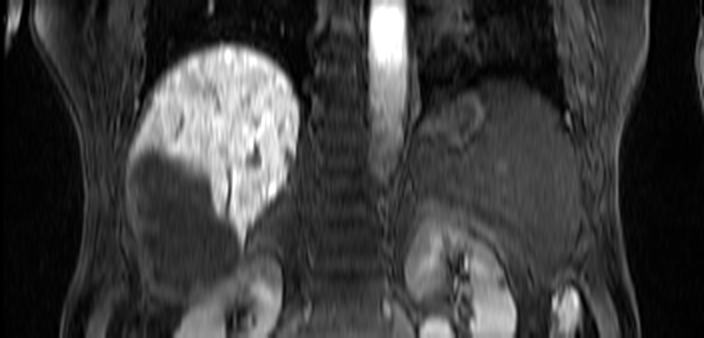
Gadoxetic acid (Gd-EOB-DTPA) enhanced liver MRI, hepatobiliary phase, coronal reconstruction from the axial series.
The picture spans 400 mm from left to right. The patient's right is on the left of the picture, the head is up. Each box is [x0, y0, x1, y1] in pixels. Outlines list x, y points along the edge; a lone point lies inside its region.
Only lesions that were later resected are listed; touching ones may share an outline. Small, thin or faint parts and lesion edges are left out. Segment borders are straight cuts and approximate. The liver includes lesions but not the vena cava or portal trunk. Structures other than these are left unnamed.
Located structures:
- Liver: [126, 42, 299, 300]
- Spleen: [454, 90, 577, 258]
- Lesion: [128, 143, 243, 300]; located in segment VI; measuring 92 mm on this slice; darker than the surrounding parenchyma